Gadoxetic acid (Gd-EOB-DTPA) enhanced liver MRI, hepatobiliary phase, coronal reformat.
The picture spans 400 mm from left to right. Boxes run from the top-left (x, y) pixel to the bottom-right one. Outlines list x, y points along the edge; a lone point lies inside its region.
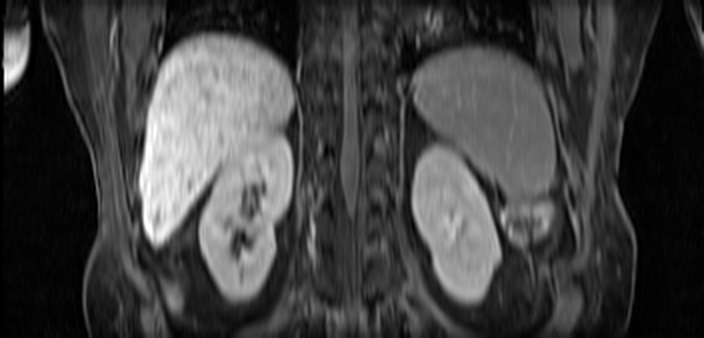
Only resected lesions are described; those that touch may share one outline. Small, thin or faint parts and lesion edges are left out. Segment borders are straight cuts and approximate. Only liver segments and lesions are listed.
Segment VI (right posterior section, inferior): outline 147,116 286,116 287,120 264,142 247,147 237,157 229,157 226,163 221,163 195,204 189,207 185,220 171,233 169,241 162,247 151,247 142,225 140,194. Segment VII (right posterior section, superior) lies at (148, 32) to (293, 116).
No lesion that was later resected is cut by this slice.